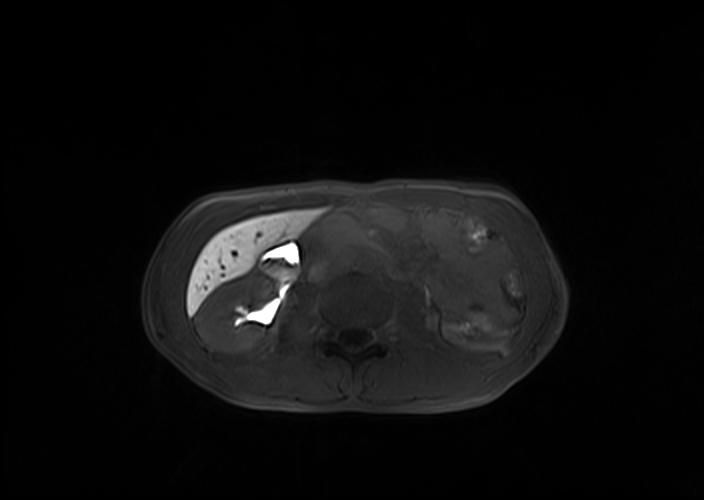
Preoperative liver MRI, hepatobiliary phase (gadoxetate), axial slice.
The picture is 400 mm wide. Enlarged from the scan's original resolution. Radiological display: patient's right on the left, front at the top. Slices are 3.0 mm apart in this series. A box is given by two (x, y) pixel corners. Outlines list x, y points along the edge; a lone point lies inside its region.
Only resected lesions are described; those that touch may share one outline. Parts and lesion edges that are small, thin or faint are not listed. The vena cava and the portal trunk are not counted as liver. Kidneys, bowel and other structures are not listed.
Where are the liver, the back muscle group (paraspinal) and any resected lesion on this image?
The liver occupies outline (318, 206) (327, 206) (327, 209) (295, 241) (284, 241) (264, 251) (243, 275) (222, 281) (191, 317) (186, 315) (186, 286) (194, 262) (216, 232) (252, 218). Right back muscle group (paraspinal): (293, 375). Left back muscle group (paraspinal): (421, 375).
This slice passes through no resected lesion.